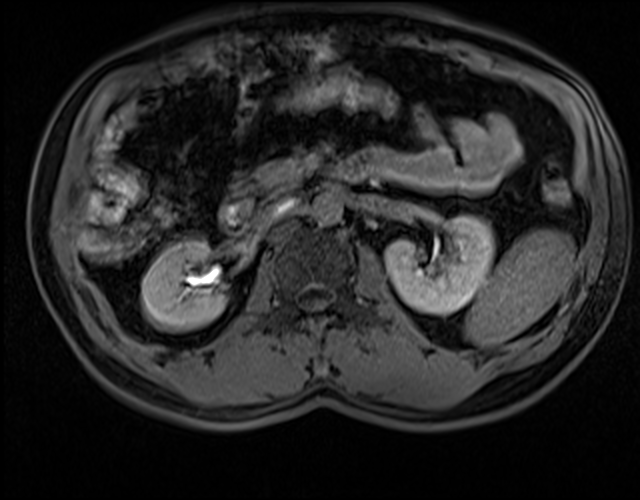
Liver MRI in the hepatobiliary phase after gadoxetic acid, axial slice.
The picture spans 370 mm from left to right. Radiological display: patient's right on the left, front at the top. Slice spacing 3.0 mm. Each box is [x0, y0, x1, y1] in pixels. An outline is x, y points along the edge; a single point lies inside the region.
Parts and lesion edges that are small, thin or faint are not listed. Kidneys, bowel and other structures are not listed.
{"spleen": "[468, 234, 571, 343]", "right paraspinal musculature": "[164, 330, 313, 403]", "left paraspinal musculature": "[324, 330, 487, 401]"}